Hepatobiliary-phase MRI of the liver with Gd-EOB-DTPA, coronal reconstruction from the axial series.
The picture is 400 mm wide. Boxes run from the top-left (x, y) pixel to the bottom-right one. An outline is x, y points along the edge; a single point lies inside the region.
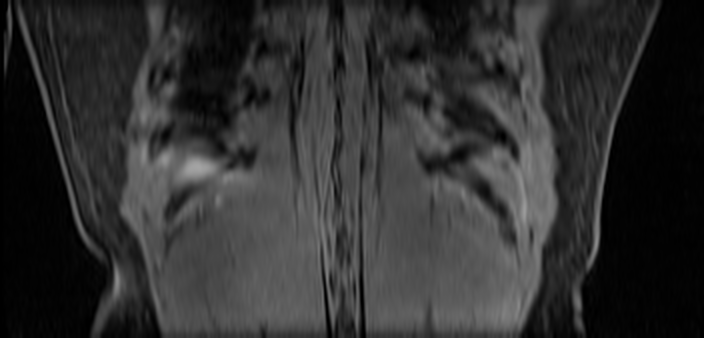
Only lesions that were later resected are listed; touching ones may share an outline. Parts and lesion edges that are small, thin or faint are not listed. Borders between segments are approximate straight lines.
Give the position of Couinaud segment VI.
(176, 158) to (215, 179).
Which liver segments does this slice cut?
Couinaud segment VI.